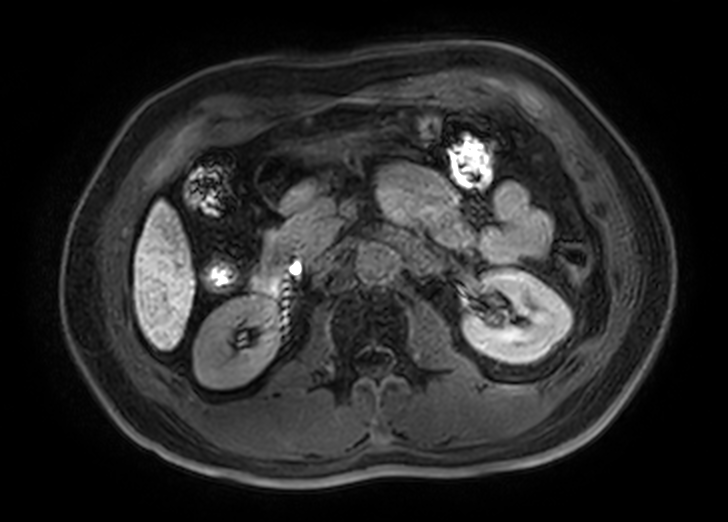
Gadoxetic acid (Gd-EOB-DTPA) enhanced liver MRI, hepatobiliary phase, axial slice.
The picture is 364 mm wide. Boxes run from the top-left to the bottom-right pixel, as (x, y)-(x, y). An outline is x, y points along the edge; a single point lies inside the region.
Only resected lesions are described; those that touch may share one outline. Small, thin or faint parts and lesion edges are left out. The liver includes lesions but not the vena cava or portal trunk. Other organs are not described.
The liver is seen at outline (158, 202) (167, 204) (177, 216) (189, 250) (193, 280) (191, 307) (181, 337) (171, 347) (158, 347) (146, 335) (134, 297) (138, 242). The right paraspinal musculature is seen at outline (312, 392) (327, 394) (334, 406) (342, 408) (350, 405) (352, 394) (363, 394) (371, 402) (359, 439) (339, 455) (254, 455) (216, 441) (206, 429) (206, 420) (222, 410). The left paraspinal musculature lies at outline (444, 382) (474, 392) (537, 390) (539, 401) (535, 415) (519, 429) (467, 445) (450, 445) (453, 435) (435, 445) (414, 445) (407, 431) (400, 431) (386, 421) (382, 398) (388, 390) (409, 388) (414, 396) (423, 396) (430, 384).
No lesion that was later resected is cut by this slice.